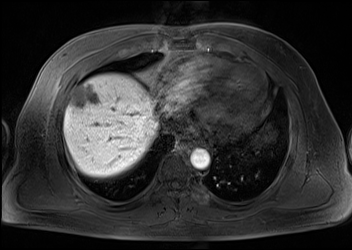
Gd-EOB-DTPA MRI, hepatobiliary phase, before liver resection, transverse slice.
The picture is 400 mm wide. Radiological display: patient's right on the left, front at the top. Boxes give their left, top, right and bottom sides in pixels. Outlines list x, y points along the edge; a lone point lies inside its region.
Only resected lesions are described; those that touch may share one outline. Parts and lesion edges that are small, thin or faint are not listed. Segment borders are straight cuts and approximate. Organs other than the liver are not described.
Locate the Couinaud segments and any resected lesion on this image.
S4 occupies outline (103, 75) (122, 77) (140, 86) (151, 101) (152, 113) (155, 120) (81, 85) (91, 78). S7: outline (145, 139) (151, 139) (151, 142) (143, 153) (122, 171) (109, 175) (88, 173) (82, 170) (71, 156) (71, 153) (75, 151). S8 lies at outline (79, 86) (82, 86) (144, 117) (152, 119) (156, 123) (154, 134) (150, 138) (71, 151) (68, 148) (64, 135) (64, 116) (70, 103) (70, 99). The lesion is seen at left=70, top=83, right=99, bottom=109, in S8, longest diameter 34 mm here, hypointense relative to the liver.